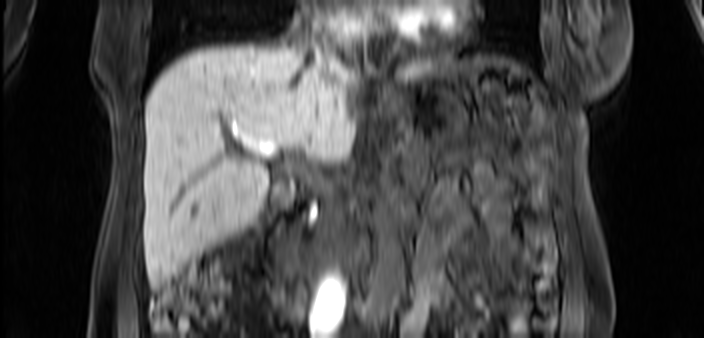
Hepatobiliary-phase MRI of the liver with Gd-EOB-DTPA, coronal reconstruction from the axial series.
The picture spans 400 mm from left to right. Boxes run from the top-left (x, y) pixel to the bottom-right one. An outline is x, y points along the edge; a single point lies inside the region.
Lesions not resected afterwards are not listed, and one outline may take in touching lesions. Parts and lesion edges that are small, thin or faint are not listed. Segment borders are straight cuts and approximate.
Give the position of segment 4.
Outline 293,42 317,43 313,52 303,54 307,63 313,63 315,90 315,109 301,128 303,136 286,136 296,83.
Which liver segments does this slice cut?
Segments 1, 2, 4, 5 and 8.
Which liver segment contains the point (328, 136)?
Segment 1.
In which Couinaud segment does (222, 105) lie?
Segment 8.